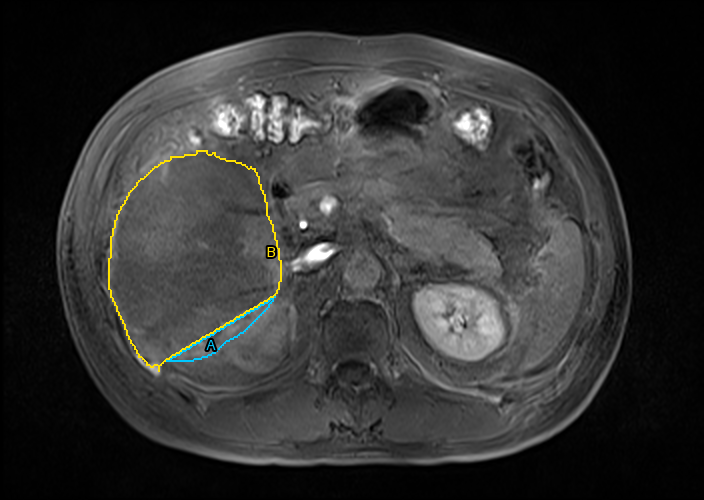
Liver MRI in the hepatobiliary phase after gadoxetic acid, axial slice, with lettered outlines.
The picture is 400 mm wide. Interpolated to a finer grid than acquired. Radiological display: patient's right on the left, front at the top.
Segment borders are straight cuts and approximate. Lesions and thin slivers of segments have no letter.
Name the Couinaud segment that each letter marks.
A: segment VI
B: segment V